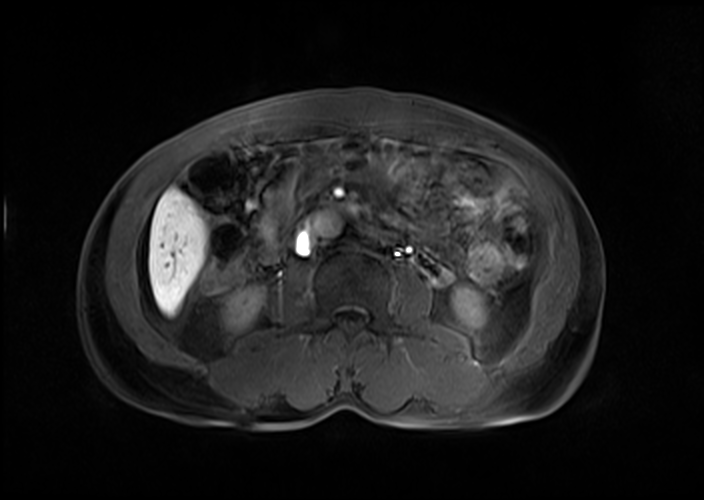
Hepatobiliary-phase MRI of the liver with Gd-EOB-DTPA, axial slice.
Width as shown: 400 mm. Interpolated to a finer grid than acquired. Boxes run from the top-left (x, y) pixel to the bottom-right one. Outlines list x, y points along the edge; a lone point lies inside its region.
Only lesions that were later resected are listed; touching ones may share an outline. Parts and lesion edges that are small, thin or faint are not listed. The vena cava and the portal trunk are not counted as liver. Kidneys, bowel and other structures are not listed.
The liver occupies outline 168,186 177,186 207,224 203,259 173,315 166,315 158,305 150,275 152,218. Right paraspinal musculature: outline 312,338 339,340 339,365 331,387 307,409 294,409 277,391 260,393 255,405 228,403 208,383 208,372 216,362 259,354 280,340 291,340 296,348 309,352. Left paraspinal musculature: outline 392,338 433,344 454,360 475,362 483,368 483,385 475,399 455,409 434,407 425,399 406,399 391,411 368,405 348,375 350,352 356,342 371,342 374,350 389,354.
No resected lesion lies on this slice.